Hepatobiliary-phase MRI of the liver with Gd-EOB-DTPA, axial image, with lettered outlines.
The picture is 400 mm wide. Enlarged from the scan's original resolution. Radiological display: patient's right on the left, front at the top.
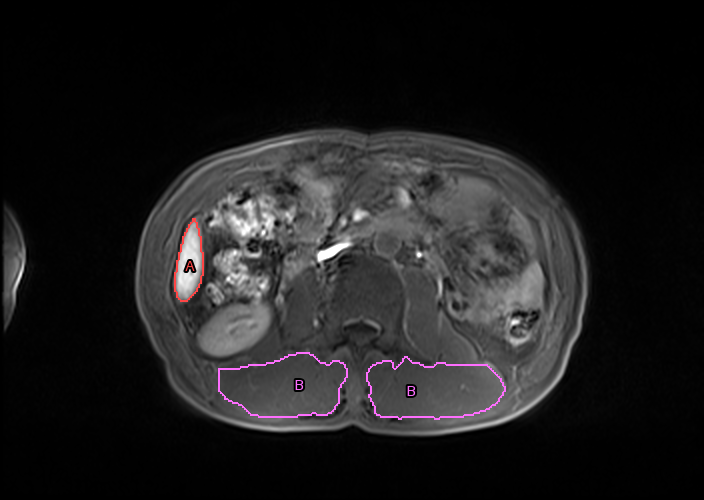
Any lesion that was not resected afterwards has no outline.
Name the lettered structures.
A: liver
B: paraspinal muscle group